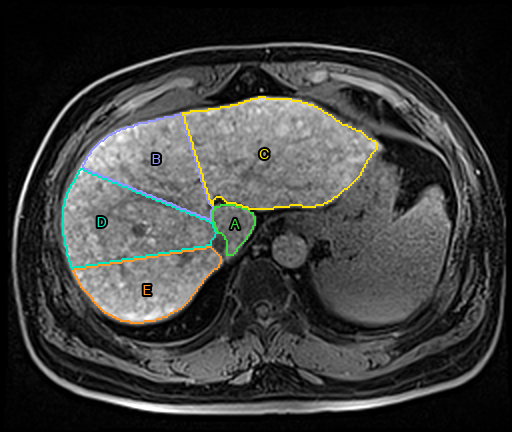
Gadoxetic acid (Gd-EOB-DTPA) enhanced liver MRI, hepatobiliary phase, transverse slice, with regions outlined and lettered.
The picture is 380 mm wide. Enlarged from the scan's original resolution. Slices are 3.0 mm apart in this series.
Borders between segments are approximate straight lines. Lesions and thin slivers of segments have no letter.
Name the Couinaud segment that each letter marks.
A: Couinaud segment I
B: Couinaud segment IV
C: Couinaud segment II
D: Couinaud segment VIII
E: Couinaud segment VII